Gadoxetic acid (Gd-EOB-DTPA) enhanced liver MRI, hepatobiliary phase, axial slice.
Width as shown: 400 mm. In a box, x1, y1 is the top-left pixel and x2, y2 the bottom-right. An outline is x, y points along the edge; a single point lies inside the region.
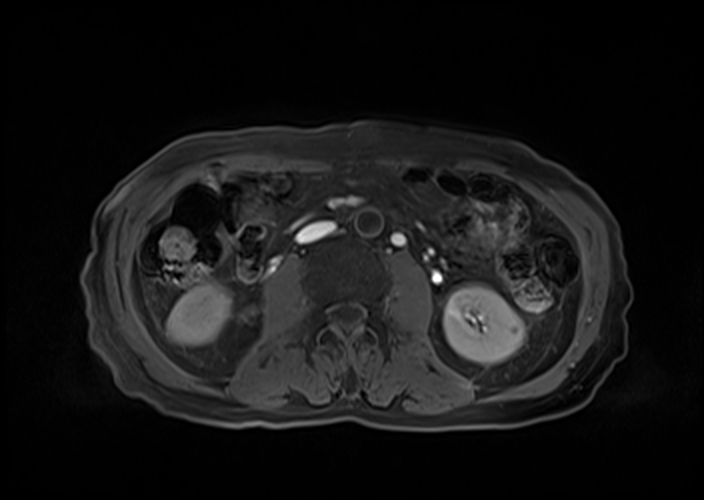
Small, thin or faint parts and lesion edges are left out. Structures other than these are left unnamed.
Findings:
- Right back muscle group (paraspinal): x1=232 y1=348 x2=341 y2=403
- Left back muscle group (paraspinal): x1=366 y1=348 x2=473 y2=413